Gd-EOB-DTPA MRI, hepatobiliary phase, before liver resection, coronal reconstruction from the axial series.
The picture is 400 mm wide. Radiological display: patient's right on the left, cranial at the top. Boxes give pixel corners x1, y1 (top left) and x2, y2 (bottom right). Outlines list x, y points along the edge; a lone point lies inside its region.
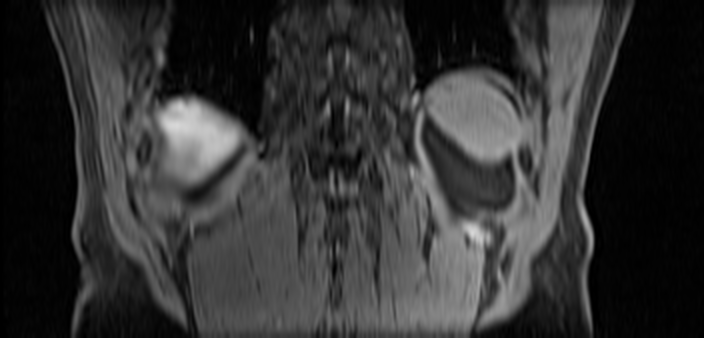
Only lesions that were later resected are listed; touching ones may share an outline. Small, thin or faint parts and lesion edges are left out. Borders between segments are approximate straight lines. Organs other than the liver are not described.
S6 lies at (217, 140). S7 is seen at (181, 115).